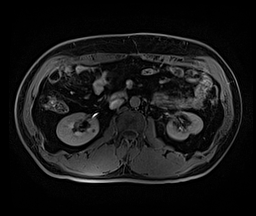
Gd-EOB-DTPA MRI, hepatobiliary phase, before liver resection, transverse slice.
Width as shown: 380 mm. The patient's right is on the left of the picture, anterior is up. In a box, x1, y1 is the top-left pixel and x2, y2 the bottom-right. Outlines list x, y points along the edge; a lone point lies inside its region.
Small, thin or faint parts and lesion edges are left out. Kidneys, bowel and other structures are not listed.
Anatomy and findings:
- Right back muscle group (paraspinal): outline 105,144 114,145 116,148 126,148 126,154 121,160 118,160 117,168 88,172 67,164 67,160 73,159 80,152 84,152 88,159 88,150 98,149
- Left back muscle group (paraspinal): outline 145,146 154,150 165,151 160,154 165,160 167,158 167,154 176,153 185,159 186,164 180,170 164,175 150,175 148,172 137,172 131,166 131,151 133,149 142,149